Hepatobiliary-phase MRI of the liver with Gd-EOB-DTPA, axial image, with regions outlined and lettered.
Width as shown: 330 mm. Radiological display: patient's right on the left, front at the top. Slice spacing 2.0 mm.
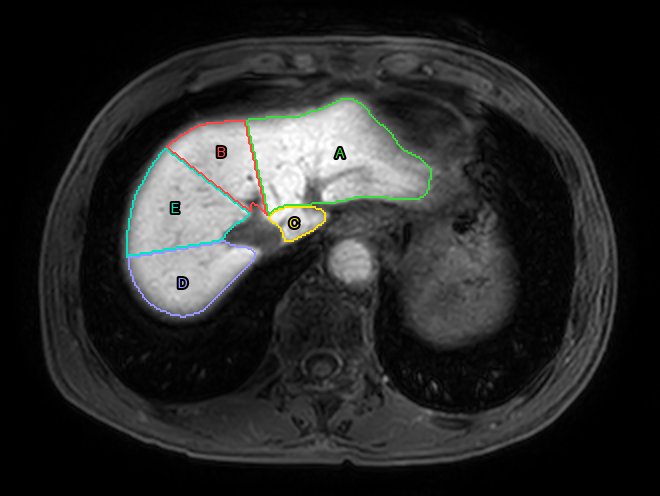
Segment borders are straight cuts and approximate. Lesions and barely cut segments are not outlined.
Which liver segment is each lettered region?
A: Couinaud segment II
B: Couinaud segment IV
C: Couinaud segment I
D: Couinaud segment VII
E: Couinaud segment VIII